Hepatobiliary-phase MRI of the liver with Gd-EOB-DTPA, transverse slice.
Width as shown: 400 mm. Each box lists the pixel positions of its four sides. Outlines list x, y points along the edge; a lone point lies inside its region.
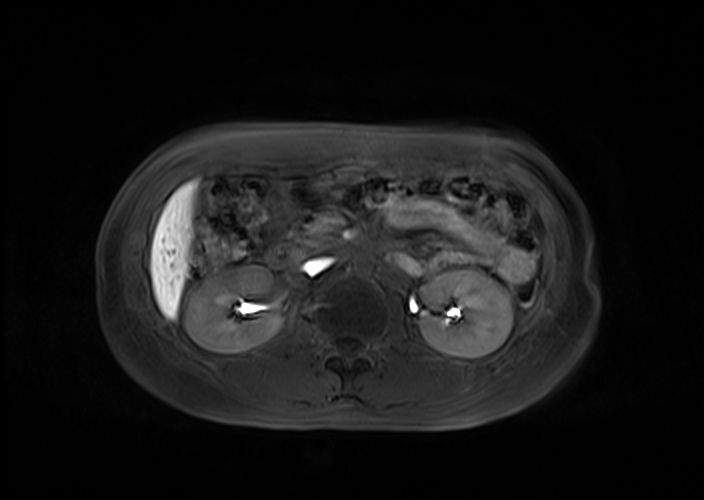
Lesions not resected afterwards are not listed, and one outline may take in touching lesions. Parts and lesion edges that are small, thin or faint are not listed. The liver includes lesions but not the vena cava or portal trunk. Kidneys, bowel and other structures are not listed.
{"liver": "left=150, top=178, right=197, bottom=319", "right back muscle group (paraspinal)": "(284, 381)", "left back muscle group (paraspinal)": "(399, 380)"}
No lesion that was later resected is cut by this slice.